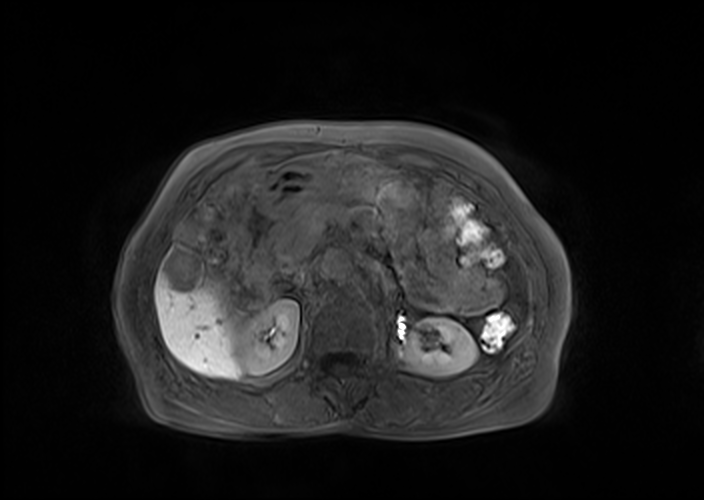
Liver MRI in the hepatobiliary phase after gadoxetic acid, transverse slice.
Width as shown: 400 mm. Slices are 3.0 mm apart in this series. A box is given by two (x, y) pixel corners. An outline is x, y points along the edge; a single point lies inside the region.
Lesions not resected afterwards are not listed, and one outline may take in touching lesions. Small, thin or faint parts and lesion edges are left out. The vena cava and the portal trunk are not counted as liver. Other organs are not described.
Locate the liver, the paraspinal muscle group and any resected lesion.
The liver lies at (154, 240)-(241, 379). The right paraspinal muscle group is seen at (297, 401). The left paraspinal muscle group lies at (389, 402). Hepatic lesion: (162, 248)-(199, 293), measuring 27 mm on this slice, hypointense relative to the liver.